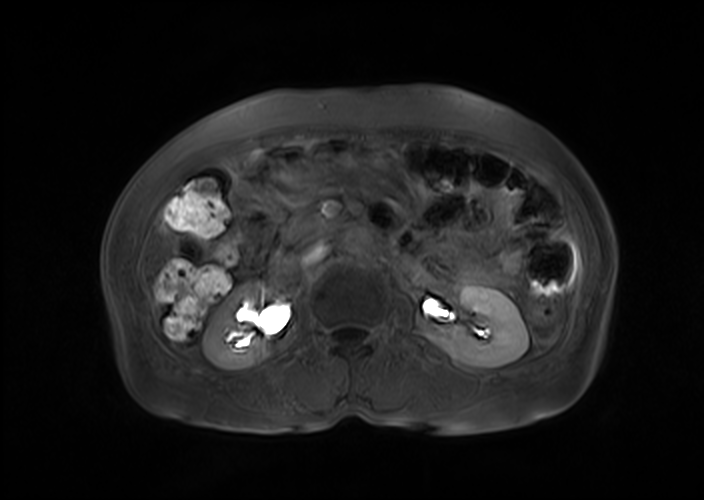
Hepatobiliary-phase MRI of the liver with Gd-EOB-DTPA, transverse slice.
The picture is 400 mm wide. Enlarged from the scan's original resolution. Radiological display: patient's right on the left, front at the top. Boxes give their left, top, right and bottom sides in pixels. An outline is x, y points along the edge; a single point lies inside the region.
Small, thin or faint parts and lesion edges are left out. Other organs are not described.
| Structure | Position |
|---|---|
| right paraspinal muscle group | (318, 382) |
| left paraspinal muscle group | (424, 383) |